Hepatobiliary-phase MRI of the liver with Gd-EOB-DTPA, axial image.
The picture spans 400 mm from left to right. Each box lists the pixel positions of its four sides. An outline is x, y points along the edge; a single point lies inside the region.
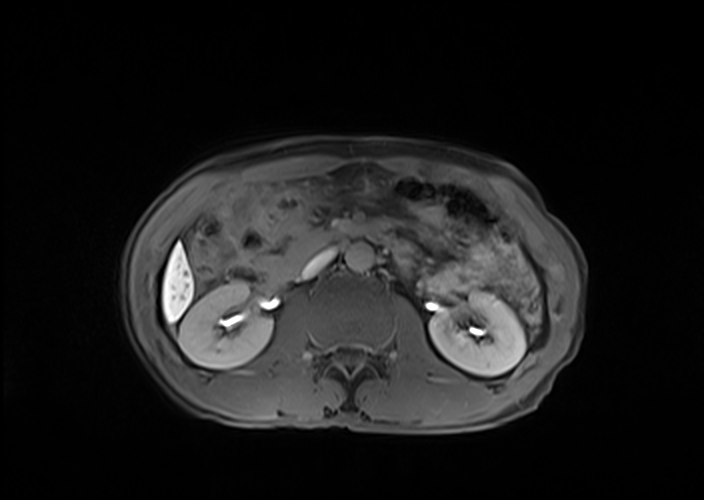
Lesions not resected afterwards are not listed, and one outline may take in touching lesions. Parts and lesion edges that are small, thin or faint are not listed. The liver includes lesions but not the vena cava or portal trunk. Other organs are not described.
Liver: outline (178, 242) (181, 242) (181, 249) (185, 252) (189, 271) (193, 276) (193, 297) (177, 321) (166, 323) (166, 314) (162, 313) (164, 272) (168, 269) (170, 254). The right paraspinal muscle group (erector spinae) is seen at (294, 392). The left paraspinal muscle group (erector spinae) lies at (404, 397).
This slice passes through no resected lesion.